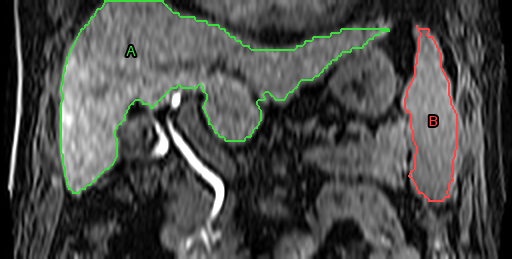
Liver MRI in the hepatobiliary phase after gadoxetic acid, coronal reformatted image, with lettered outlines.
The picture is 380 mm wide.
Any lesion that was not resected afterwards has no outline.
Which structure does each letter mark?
A: liver
B: spleen